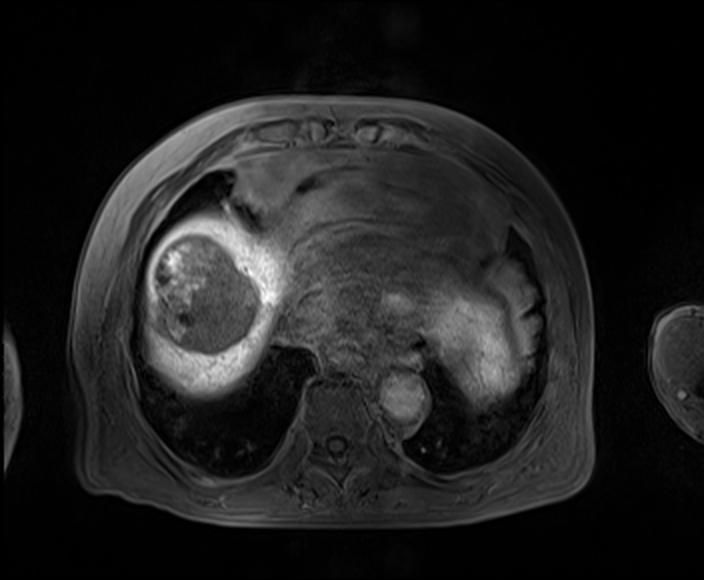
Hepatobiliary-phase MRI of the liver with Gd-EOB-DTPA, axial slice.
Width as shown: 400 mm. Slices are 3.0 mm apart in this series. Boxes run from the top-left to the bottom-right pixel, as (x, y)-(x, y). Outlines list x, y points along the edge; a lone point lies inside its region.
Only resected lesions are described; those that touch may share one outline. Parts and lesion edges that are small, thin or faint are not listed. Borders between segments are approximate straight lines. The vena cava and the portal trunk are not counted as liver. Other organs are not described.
Located structures:
- Liver: outline (196, 216) (213, 216) (227, 222) (248, 242) (267, 250) (281, 268) (281, 291) (269, 316) (261, 349) (249, 369) (217, 393) (192, 393) (178, 387) (162, 373) (160, 362) (154, 361) (148, 345) (146, 290) (150, 260) (160, 242) (176, 226) and outline (452, 298) (475, 298) (495, 308) (511, 362) (511, 381) (505, 387) (478, 387) (472, 381) (472, 356) (465, 351) (446, 349) (436, 341) (434, 320) (440, 308)
- Hepatic lesion: outline (184, 232) (211, 232) (259, 286) (259, 309) (251, 333) (219, 355) (184, 353) (160, 339) (154, 331) (158, 303) (156, 260) (164, 244); in segment 8; 73 mm across on this slice; hypointense to the surrounding liver